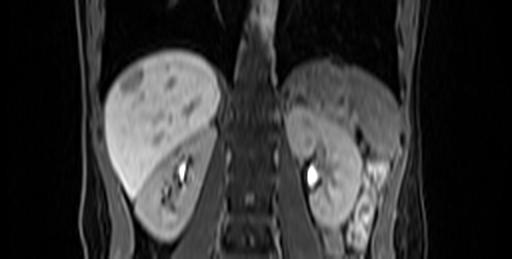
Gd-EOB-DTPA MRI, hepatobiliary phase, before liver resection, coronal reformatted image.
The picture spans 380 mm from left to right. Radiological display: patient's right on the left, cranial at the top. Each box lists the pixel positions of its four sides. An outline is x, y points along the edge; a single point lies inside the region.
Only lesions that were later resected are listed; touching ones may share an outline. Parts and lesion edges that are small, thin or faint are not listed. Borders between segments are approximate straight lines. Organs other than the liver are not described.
Segment VI: (139, 136). Segment VII lies at (172, 78). The hepatic lesion lies at left=120, top=65, right=143, bottom=92, in segment VII, longest diameter 23 mm here, hypointense relative to the liver.